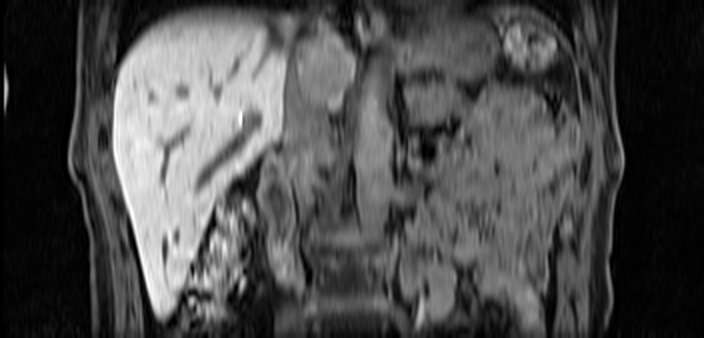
Gadoxetic acid (Gd-EOB-DTPA) enhanced liver MRI, hepatobiliary phase, coronal reformat.
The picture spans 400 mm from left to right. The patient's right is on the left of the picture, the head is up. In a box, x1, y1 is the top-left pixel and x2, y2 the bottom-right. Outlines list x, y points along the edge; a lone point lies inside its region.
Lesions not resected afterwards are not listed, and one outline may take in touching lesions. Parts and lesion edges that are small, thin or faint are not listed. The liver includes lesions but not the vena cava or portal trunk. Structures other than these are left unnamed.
The liver is seen at outline 176,11 257,11 265,21 290,21 295,35 287,48 291,61 283,85 281,141 255,157 250,168 233,175 225,194 211,207 195,257 187,260 179,299 165,320 157,321 114,162 112,112 118,70 126,54 151,26 and point (325, 73). The focal liver lesion occupies outline 301,42 334,42 351,64 351,83 345,85 345,93 335,104 332,99 304,98 298,83 300,70 296,67, longest diameter 39 mm here.